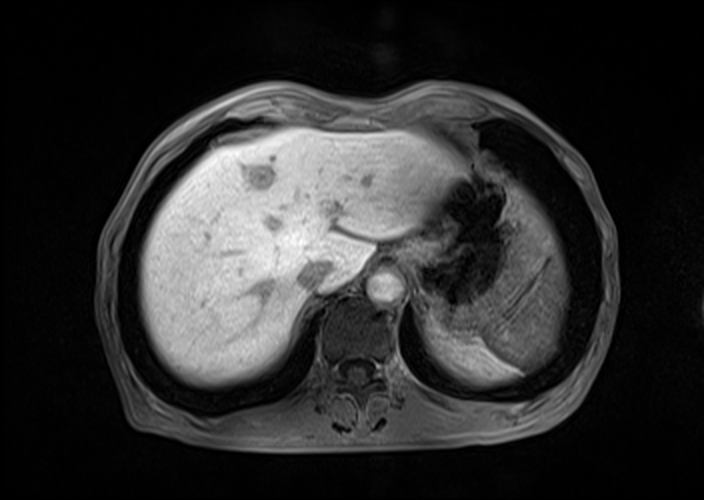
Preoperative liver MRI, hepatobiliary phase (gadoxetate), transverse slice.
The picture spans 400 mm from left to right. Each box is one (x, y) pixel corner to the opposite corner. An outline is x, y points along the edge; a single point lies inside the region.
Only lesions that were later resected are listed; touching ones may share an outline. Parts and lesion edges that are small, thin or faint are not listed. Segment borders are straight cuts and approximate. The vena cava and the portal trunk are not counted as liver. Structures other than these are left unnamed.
The liver is seen at (138, 128) to (449, 389). The spleen is seen at (490, 274) to (559, 357). The liver lesion lies at (248, 164) to (277, 191), lying in segment IV, measuring 17 mm on this slice, hypointense relative to the liver.